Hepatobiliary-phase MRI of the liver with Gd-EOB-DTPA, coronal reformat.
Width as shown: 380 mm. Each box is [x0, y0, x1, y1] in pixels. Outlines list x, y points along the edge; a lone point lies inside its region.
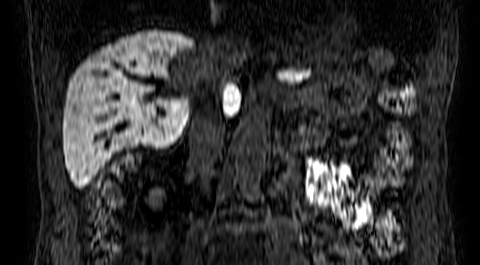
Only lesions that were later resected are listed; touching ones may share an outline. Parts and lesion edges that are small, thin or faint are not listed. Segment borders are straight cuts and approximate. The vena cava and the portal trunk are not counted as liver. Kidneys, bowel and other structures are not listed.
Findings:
- Liver: [63, 33, 223, 186] and [222, 83, 240, 115] and [279, 68, 308, 82]
- Focal liver lesion: [169, 48, 223, 90]; in segment VII, partly also segment VIII; longest diameter 44 mm here; hypointense to the surrounding liver